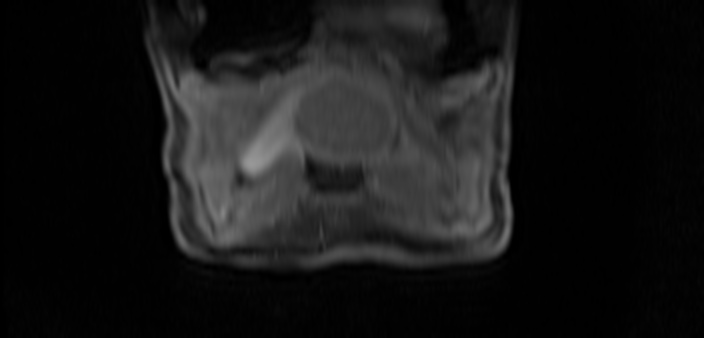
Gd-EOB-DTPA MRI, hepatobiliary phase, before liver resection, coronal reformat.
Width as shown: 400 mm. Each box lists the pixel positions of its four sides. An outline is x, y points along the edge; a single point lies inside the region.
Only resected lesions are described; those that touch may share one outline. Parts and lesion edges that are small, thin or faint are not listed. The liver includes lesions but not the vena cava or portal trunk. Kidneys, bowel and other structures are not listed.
Located structures:
- Liver: (341, 121)
- Hepatic lesion: outline (333, 74) (360, 79) (363, 90) (376, 90) (385, 109) (395, 112) (395, 141) (367, 154) (370, 168) (316, 157) (294, 125) (296, 101) (316, 88) (312, 80); 61 mm across on this slice; hypointense to the surrounding liver